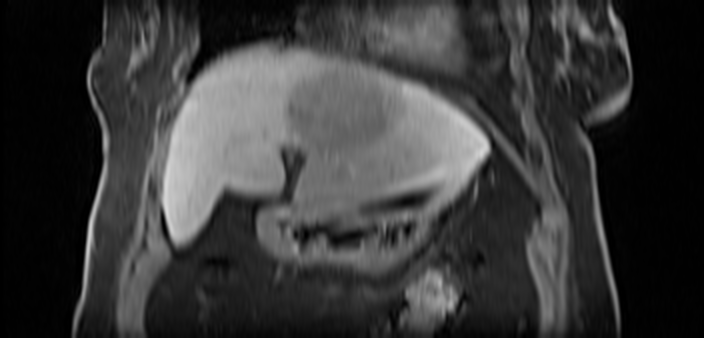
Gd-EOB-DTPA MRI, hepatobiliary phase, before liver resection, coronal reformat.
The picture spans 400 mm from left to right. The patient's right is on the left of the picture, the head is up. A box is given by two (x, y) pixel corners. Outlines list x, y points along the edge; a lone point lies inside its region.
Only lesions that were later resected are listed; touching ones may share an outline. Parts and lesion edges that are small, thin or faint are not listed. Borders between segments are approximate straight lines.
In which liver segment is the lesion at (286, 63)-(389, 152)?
Couinaud segment II with extension into Couinaud segment IV.
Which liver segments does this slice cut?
Couinaud segments II, III, IV, V and VIII.
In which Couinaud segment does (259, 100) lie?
Couinaud segment IV.
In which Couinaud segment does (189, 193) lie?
Couinaud segment V.
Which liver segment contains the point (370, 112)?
Couinaud segment II.
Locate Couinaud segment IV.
Outline (257, 42) (329, 58) (329, 114) (307, 126) (294, 147) (281, 149) (285, 172) (273, 194) (242, 194) (232, 184) (222, 189) (208, 172) (208, 112) (184, 104) (219, 58).
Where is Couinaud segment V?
Outline (169, 153) (207, 153) (207, 172) (221, 186) (221, 194) (213, 202) (205, 225) (195, 233) (192, 242) (185, 242) (182, 247) (172, 241) (162, 199) (164, 165).